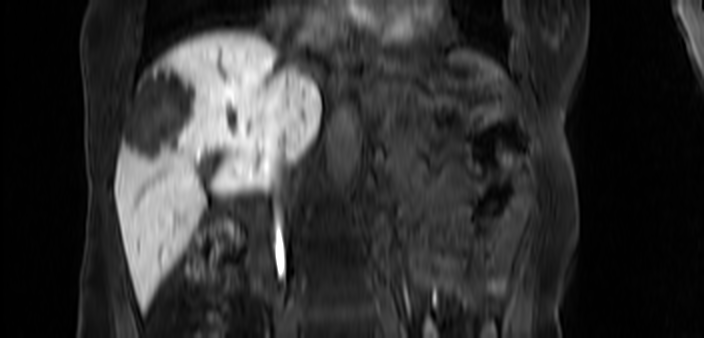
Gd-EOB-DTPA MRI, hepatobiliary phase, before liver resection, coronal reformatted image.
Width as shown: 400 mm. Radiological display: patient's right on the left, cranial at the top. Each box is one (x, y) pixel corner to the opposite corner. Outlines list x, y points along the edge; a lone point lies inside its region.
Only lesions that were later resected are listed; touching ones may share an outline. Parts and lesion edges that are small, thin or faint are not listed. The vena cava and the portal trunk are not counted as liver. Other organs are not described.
The liver occupies outline 195,32 254,32 267,43 275,79 285,69 298,69 317,85 319,125 315,141 309,143 303,157 281,165 276,189 235,189 233,194 207,196 187,246 161,276 143,316 122,246 114,194 122,117 124,107 132,104 144,70. Hepatic lesion: outline 147,69 176,69 185,79 191,80 195,96 193,114 189,117 189,125 181,128 177,146 163,147 159,157 138,157 136,152 130,151 128,143 122,141 128,125 126,117 136,104, longest diameter 55 mm here, hypointense relative to the liver.